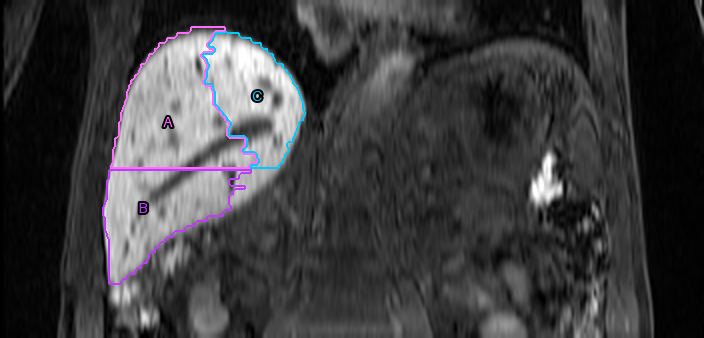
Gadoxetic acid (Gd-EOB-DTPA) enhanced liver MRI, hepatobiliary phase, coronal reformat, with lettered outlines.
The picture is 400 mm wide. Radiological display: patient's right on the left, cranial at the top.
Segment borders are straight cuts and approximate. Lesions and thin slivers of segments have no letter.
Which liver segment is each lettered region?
A: S8
B: S5
C: S7